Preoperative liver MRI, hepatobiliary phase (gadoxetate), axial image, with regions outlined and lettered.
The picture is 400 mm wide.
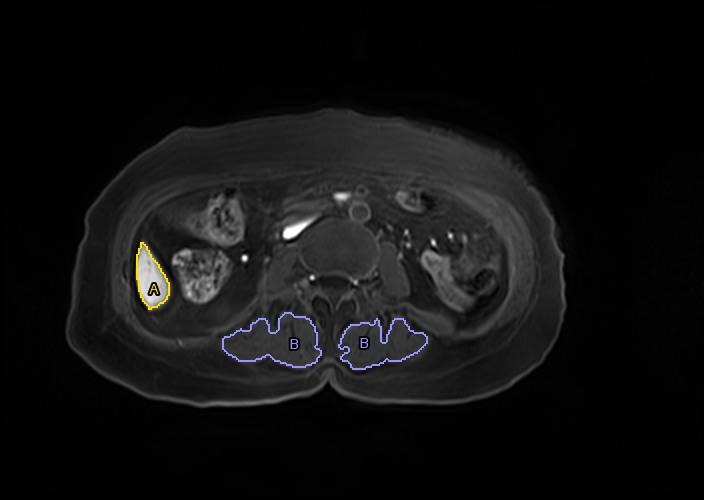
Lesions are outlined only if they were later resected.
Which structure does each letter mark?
A: liver
B: paraspinal muscle group